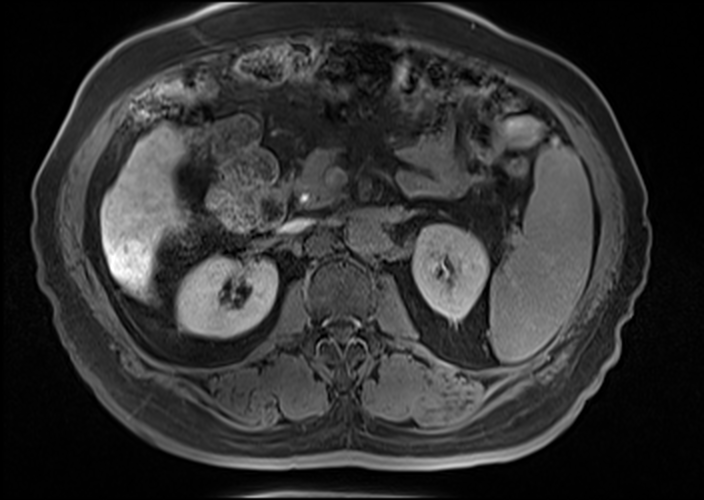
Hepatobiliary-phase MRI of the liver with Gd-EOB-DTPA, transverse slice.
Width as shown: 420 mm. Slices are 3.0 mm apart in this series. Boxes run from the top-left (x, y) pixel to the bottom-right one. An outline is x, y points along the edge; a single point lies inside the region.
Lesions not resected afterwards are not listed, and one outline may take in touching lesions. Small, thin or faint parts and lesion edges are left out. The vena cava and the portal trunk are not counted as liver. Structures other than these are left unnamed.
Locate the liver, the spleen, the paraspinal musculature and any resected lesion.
The liver is seen at outline 148,138 159,138 165,144 165,173 175,199 155,241 147,250 149,301 142,301 108,269 108,254 104,251 100,227 100,204 118,181 134,146. The spleen is seen at outline 560,148 575,156 583,170 593,210 583,281 573,303 535,349 519,359 504,359 494,349 492,335 494,276 522,243 542,156. The right paraspinal musculature lies at outline 278,356 301,358 306,364 323,360 333,372 327,386 327,407 319,415 280,417 273,425 262,425 236,415 210,389 210,380 220,374 238,368 259,370. The left paraspinal musculature is seen at outline 394,356 479,382 483,386 479,407 471,415 439,427 374,415 364,405 364,388 356,375 358,366 371,360 375,364 371,377 377,380 382,358.
No lesion that was later resected is cut by this slice.